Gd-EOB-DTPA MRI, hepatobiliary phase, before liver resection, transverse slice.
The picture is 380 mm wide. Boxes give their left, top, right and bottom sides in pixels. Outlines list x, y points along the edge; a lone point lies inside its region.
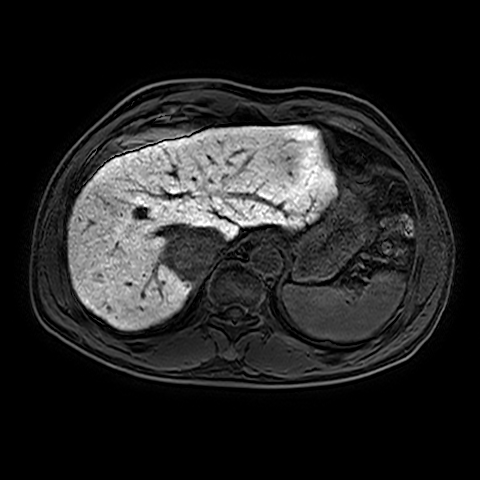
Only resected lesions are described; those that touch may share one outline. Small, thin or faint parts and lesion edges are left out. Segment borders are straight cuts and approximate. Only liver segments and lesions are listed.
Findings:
- Segment I (caudate lobe): outline (210, 213) (236, 223) (239, 226) (237, 233) (233, 237) (227, 238) (218, 229) (201, 225) (204, 216)
- Segment II (left lateral section, superior): left=196, top=125, right=335, bottom=227
- Segment IV (left medial section): outline (194, 135) (211, 208) (211, 212) (204, 215) (181, 199) (186, 198) (187, 192) (172, 192) (124, 157) (163, 142)
- Segment VII (right posterior section, superior): outline (202, 231) (212, 236) (217, 245) (214, 260) (188, 288) (179, 308) (155, 323) (136, 329) (119, 328) (88, 307) (74, 287) (69, 264) (71, 256)
- Segment VIII (right anterior section, superior): outline (121, 157) (170, 191) (165, 190) (163, 194) (168, 200) (180, 199) (200, 213) (203, 216) (200, 225) (194, 225) (201, 231) (69, 256) (70, 221) (78, 197) (99, 170) (112, 160)
- Hepatic lesion: left=160, top=227, right=217, bottom=282; lying in segment VII; 47 mm across on this slice; hypointense relative to the liver